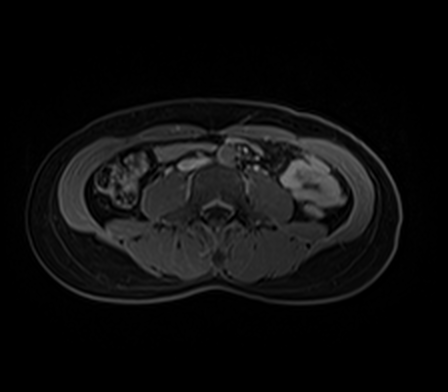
Preoperative liver MRI, hepatobiliary phase (gadoxetate), transverse slice.
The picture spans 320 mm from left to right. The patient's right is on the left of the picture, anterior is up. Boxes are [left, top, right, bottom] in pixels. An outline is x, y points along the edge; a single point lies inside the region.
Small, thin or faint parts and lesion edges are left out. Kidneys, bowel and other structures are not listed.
The right paraspinal musculature lies at [124, 230, 207, 281]. The left paraspinal musculature is seen at [228, 230, 307, 279].